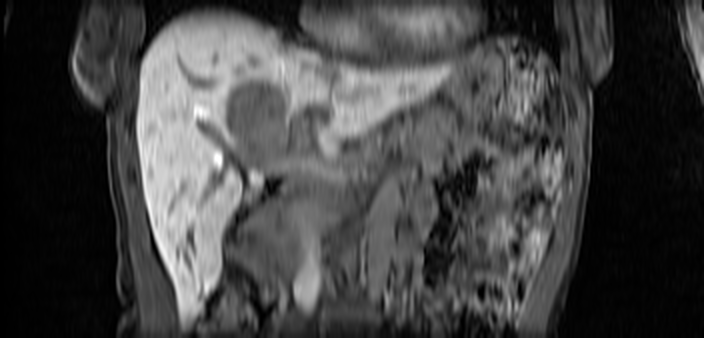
Hepatobiliary-phase MRI of the liver with Gd-EOB-DTPA, coronal reformatted image.
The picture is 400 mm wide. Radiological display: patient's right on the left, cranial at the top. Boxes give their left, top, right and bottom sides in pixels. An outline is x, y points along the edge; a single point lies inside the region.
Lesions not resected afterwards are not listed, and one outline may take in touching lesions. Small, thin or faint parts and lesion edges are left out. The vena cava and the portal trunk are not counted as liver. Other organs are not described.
Liver: outline (188, 11) (245, 11) (277, 48) (315, 48) (317, 63) (352, 63) (355, 74) (418, 74) (433, 63) (451, 72) (366, 136) (343, 136) (338, 163) (321, 163) (318, 151) (332, 105) (289, 122) (286, 152) (231, 152) (243, 183) (219, 244) (219, 278) (201, 297) (205, 310) (180, 326) (142, 188) (136, 112) (150, 43). The liver lesion lies at outline (253, 74) (272, 74) (275, 83) (285, 91) (287, 114) (283, 120) (293, 138) (286, 152) (238, 151) (236, 138) (228, 125) (228, 101) (230, 91), measuring 48 mm on this slice, darker than the surrounding parenchyma.